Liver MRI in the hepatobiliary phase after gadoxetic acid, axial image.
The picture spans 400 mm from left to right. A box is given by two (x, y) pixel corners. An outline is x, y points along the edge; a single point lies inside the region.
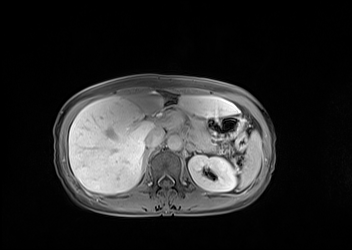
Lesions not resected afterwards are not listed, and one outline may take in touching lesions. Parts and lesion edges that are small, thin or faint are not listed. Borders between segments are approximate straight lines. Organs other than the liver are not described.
{"Couinaud segment I": "(176, 118)", "Couinaud segment III": "(179, 95)-(240, 117)", "Couinaud segment V": "outline (113, 96) (129, 101) (144, 113) (144, 116) (140, 119) (142, 121) (150, 121) (153, 123) (153, 126) (144, 137) (143, 153) (70, 130) (71, 124) (76, 116) (87, 105) (100, 99)", "Couinaud segment VI": "outline (69, 130) (141, 153) (142, 167) (138, 182) (132, 188) (124, 192) (113, 194) (105, 194) (86, 188) (75, 176) (70, 164)"}
No resected lesion lies on this slice.